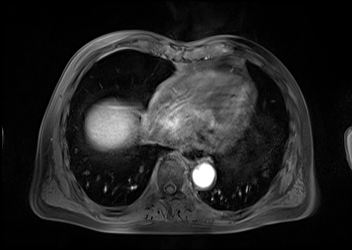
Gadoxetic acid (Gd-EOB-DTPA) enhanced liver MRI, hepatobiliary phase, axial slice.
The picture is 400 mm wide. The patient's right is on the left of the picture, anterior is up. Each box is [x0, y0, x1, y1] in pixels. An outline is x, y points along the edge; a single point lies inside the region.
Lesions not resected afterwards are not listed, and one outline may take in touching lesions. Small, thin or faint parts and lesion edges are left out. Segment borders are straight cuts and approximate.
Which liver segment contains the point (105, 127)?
Segment VIII.
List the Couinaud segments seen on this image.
Segments IV and VIII.
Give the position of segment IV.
Outline 113,98 119,101 125,102 129,105 131,105 137,110 139,115 139,119 136,125 132,123 124,116 122,116 122,115 116,109 110,106 109,104 105,101.